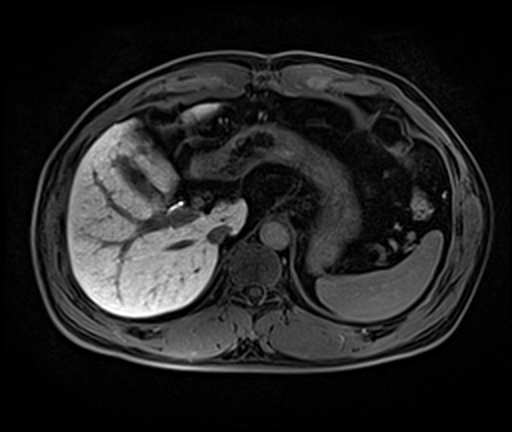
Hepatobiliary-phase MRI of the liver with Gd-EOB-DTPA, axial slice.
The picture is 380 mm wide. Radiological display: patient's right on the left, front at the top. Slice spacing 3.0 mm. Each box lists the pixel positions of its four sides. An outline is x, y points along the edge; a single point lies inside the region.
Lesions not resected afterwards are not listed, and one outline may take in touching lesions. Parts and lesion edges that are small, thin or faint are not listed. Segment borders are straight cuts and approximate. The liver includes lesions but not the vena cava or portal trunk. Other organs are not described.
The liver occupies outline (128, 120) (141, 151) (175, 172) (173, 187) (160, 191) (129, 157) (113, 166) (132, 190) (157, 202) (141, 222) (144, 232) (181, 228) (220, 202) (243, 200) (247, 208) (237, 233) (225, 225) (207, 232) (217, 255) (201, 291) (151, 315) (120, 315) (96, 303) (80, 285) (68, 247) (78, 166) (106, 130) and outline (202, 104) (213, 104) (215, 107) (211, 111) (208, 111) (207, 113) (200, 115) (199, 117) (190, 117) (188, 115) (188, 112) (192, 108) (195, 108) (196, 106) (201, 106). The spleen lies at outline (434, 230) (441, 234) (441, 251) (437, 263) (419, 293) (401, 309) (383, 317) (352, 317) (330, 309) (316, 293) (318, 278) (353, 280) (354, 276) (387, 272) (397, 268) (410, 259) (420, 242).
No resected lesion lies on this slice.